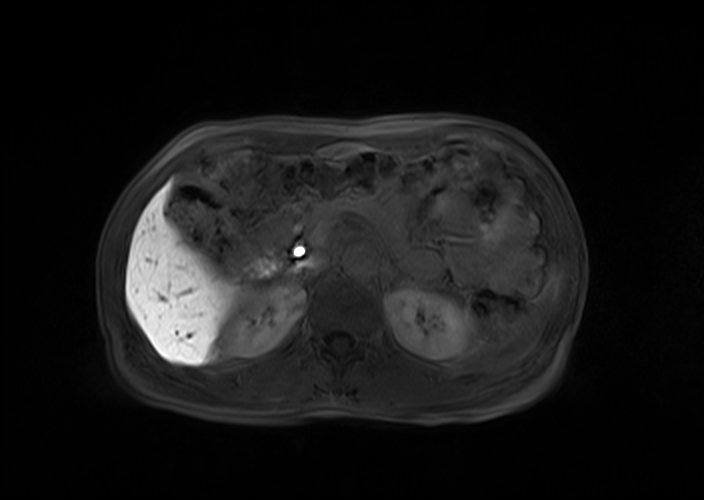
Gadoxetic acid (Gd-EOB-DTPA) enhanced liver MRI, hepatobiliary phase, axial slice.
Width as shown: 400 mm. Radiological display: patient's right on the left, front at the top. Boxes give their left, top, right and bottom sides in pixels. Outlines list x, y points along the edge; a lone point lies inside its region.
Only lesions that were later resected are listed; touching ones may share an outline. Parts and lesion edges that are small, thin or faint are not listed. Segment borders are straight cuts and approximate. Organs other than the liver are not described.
Segment V is seen at outline (168, 178) (173, 181) (163, 204) (163, 217) (173, 226) (175, 235) (191, 252) (197, 265) (203, 268) (219, 297) (126, 297) (126, 274) (134, 234) (144, 210). Segment VI is seen at outline (188, 296) (221, 298) (219, 333) (213, 336) (209, 355) (201, 365) (170, 361) (158, 353) (142, 324) (126, 305) (126, 298).
No resected lesion lies on this slice.